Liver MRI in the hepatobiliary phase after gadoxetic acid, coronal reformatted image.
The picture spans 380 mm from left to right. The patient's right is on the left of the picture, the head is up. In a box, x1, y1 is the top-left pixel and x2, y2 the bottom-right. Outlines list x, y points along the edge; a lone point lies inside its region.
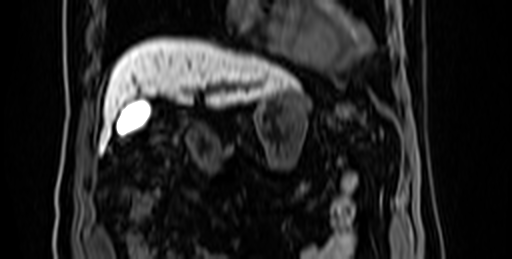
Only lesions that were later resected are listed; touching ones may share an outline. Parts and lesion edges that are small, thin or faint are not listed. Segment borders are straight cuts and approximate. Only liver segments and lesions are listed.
{"segment II (left lateral section, superior)": "x1=204 y1=45 x2=299 y2=88", "segment III (left lateral section, inferior)": "x1=206 y1=89 x2=283 y2=108", "segment IV (left medial section)": "x1=122 y1=36 x2=207 y2=104", "segment V (right anterior section, inferior)": "outline 106,105 116,105 117,112 115,116 111,118 111,124 109,126 109,136 100,152 100,138 102,136 102,130 104,128 104,110 106,108", "segment VIII (right anterior section, superior)": "outline 122,57 127,65 123,74 123,95 121,98 123,104 106,104 106,94 108,91 110,78 118,61 120,61"}